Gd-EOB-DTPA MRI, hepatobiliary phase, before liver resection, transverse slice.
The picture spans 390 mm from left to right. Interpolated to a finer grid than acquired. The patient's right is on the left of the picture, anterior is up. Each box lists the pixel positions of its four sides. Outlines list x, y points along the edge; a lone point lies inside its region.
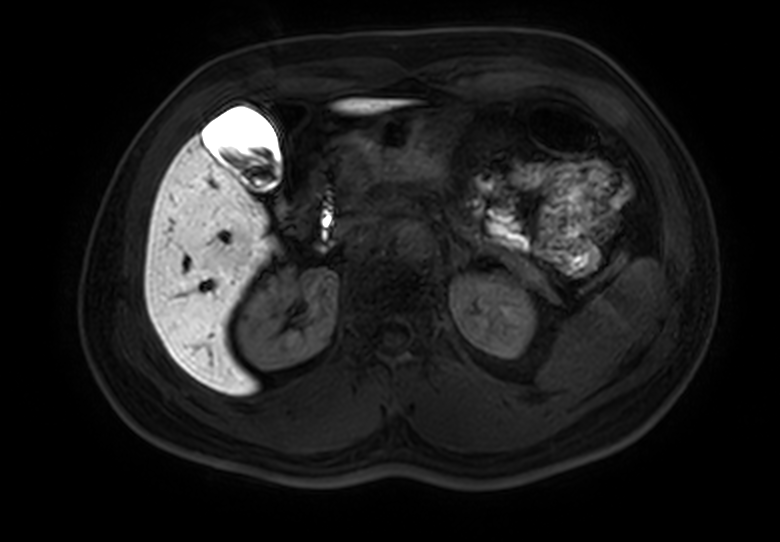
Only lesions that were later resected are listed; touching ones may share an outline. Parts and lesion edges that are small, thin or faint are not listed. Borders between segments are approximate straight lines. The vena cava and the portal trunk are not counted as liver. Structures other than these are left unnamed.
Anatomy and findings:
- Liver: left=142, top=136, right=271, bottom=399 and left=334, top=98, right=421, bottom=117
- Spleen: outline (636, 262) (651, 262) (659, 282) (659, 301) (645, 327) (597, 375) (582, 377) (567, 387) (544, 387) (540, 370) (550, 359) (558, 336) (574, 318) (585, 316) (594, 304) (599, 304) (628, 273) (630, 264)
- Right paraspinal muscle group (erector spinae): left=238, top=364, right=389, bottom=451
- Left paraspinal muscle group (erector spinae): left=398, top=362, right=541, bottom=451